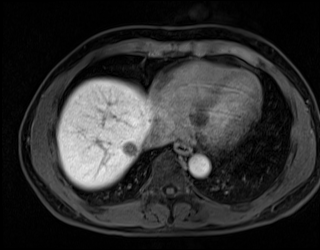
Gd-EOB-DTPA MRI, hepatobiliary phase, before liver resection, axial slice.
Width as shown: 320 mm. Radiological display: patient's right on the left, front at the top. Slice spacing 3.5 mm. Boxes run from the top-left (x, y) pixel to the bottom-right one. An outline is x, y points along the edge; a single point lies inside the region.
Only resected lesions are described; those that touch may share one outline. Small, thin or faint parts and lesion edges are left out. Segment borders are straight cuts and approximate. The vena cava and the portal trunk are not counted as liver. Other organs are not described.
{"liver": "outline 97,80 118,83 133,93 145,114 143,128 145,132 137,153 121,173 98,186 86,186 75,181 66,172 58,154 56,130 60,116 70,96 85,83", "lesion": "outline 126,142 131,142 137,146 137,152 134,155 127,156 122,152 121,146; located in Couinaud segment VII; longest diameter 18 mm here; hypointense to the surrounding liver"}